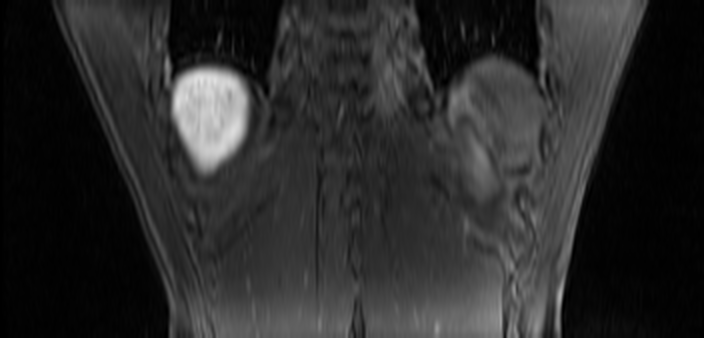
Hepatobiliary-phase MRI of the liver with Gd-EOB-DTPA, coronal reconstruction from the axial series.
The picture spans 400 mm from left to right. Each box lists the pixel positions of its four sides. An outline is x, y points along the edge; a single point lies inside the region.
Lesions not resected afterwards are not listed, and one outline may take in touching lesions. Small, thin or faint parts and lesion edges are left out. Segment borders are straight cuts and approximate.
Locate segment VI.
Outline (184, 148) (239, 148) (239, 151) (231, 154) (230, 163) (223, 163) (208, 179) (201, 179) (190, 154) (185, 152).
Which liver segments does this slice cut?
Segments VI and VII.
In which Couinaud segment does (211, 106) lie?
Segment VII.